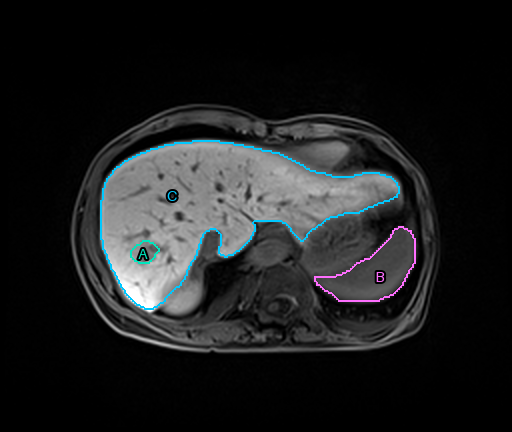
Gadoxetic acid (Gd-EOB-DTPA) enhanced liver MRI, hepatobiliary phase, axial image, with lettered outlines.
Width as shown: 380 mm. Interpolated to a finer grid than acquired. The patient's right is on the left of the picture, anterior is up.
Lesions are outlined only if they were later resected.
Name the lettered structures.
A: lesion (later resected)
B: spleen
C: liver